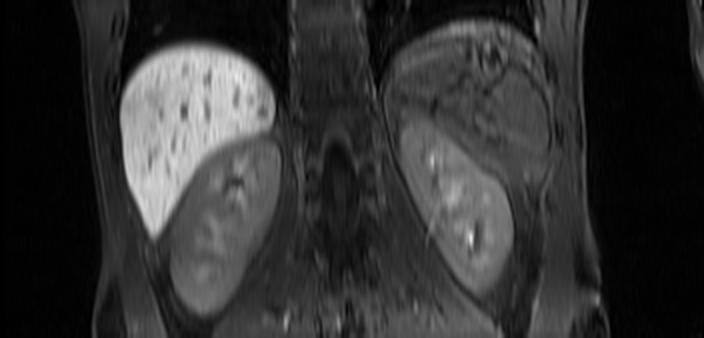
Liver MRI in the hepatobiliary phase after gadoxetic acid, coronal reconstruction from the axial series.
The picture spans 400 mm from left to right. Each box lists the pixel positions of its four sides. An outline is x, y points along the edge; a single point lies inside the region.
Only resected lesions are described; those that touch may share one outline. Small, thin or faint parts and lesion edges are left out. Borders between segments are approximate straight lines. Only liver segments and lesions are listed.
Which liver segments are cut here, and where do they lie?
Couinaud segment VI occupies outline (121, 111) (273, 111) (273, 114) (266, 131) (259, 131) (256, 136) (239, 136) (236, 142) (224, 142) (209, 157) (201, 159) (177, 196) (161, 230) (156, 237) (151, 237) (126, 178). Couinaud segment VII: outline (179, 42) (206, 42) (209, 48) (225, 48) (227, 53) (244, 58) (265, 80) (271, 91) (273, 110) (122, 110) (128, 85) (140, 64) (153, 53) (162, 53) (164, 48) (176, 48).
This slice passes through no resected lesion.